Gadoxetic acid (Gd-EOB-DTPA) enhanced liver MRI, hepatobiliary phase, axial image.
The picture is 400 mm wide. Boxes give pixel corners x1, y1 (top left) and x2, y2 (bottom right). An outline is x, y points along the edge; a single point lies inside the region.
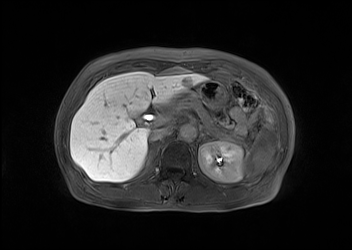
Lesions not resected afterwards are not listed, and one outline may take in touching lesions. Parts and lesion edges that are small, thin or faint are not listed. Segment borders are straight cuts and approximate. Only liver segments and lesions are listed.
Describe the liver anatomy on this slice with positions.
Segment 3 is seen at outline 181,75 198,75 205,77 206,79 176,92 164,102 152,102 155,96 153,88 154,77 174,77. Segment 4 occupies outline 131,72 146,72 153,77 152,85 149,90 149,104 138,116 104,81 112,77. Segment 5 occupies outline 103,82 136,116 136,117 128,116 134,125 139,129 147,129 149,131 147,136 71,134 71,125 74,116 85,101 90,91. Segment 6 lies at outline 71,135 146,137 146,152 143,162 132,177 121,182 94,180 72,158 70,148.
This slice passes through no resected lesion.